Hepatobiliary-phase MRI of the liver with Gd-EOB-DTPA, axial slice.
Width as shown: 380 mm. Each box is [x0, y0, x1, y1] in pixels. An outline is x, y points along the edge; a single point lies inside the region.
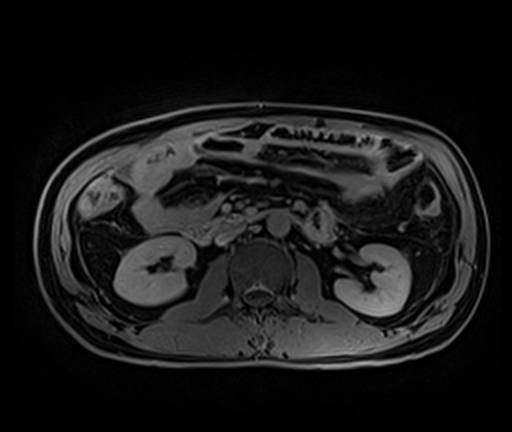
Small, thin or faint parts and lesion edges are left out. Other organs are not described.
The right paraspinal muscle group (erector spinae) occupies [142, 318, 255, 357]. The left paraspinal muscle group (erector spinae) is seen at [264, 318, 383, 357].